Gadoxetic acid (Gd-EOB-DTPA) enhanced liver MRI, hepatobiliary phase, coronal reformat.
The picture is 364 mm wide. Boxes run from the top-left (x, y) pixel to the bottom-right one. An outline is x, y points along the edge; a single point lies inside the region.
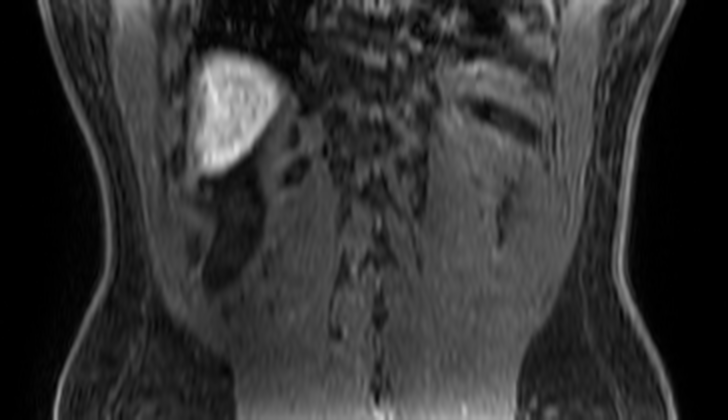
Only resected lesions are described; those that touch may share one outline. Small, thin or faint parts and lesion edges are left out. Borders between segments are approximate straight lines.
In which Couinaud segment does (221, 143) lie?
Segment VI.
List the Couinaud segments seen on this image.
Segments VI and VII.
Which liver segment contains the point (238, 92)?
Segment VII.